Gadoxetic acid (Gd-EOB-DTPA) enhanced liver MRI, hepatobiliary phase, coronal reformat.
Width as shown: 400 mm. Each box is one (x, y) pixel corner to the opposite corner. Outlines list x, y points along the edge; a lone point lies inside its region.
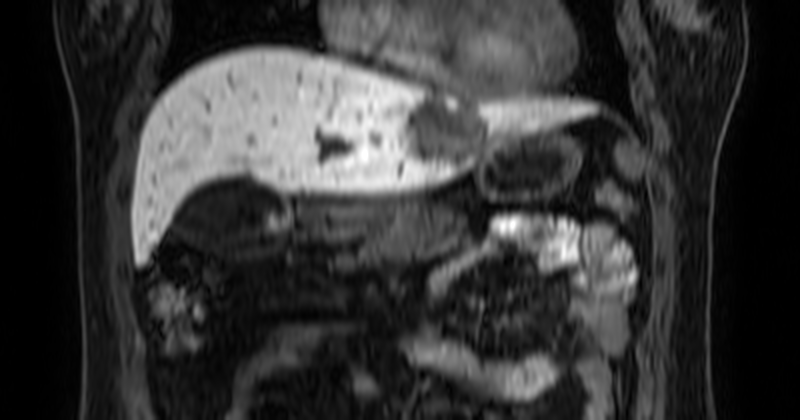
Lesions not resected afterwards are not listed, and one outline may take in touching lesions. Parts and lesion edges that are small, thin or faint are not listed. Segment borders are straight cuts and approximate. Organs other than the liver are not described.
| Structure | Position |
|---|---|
| Couinaud segment II | (398, 115) |
| Couinaud segment III | (364, 171) |
| Couinaud segment IV | (283, 102) |
| Couinaud segment V | (158, 191) |
| Couinaud segment VIII | (190, 126) |
| focal liver lesion | (402, 92) to (503, 167); lying in Couinaud segment II with extension into Couinaud segment III; 51 mm across on this slice; hypointense relative to the liver |